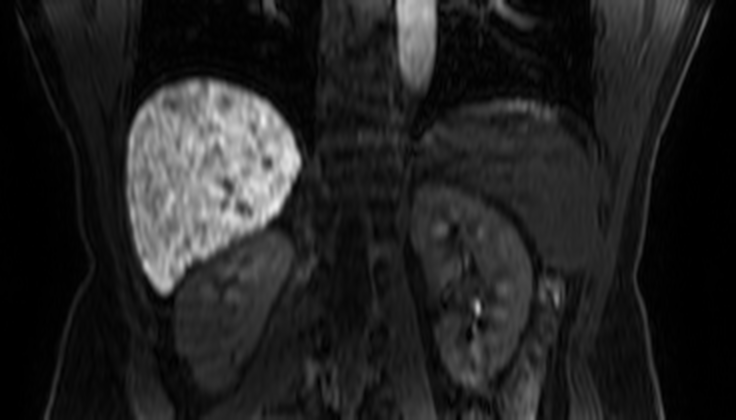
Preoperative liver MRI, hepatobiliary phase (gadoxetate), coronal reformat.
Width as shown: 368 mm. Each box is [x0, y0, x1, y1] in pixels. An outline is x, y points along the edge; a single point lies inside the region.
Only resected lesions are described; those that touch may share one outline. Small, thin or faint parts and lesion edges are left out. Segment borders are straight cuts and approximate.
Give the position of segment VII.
Outline 181,80 226,80 229,88 248,88 274,104 281,118 291,125 299,149 301,158 295,182 126,183 130,129 144,122 136,113 151,96 158,94 159,88 170,88.
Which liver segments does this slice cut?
Segments VI and VII.
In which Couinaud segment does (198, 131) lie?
Segment VII.